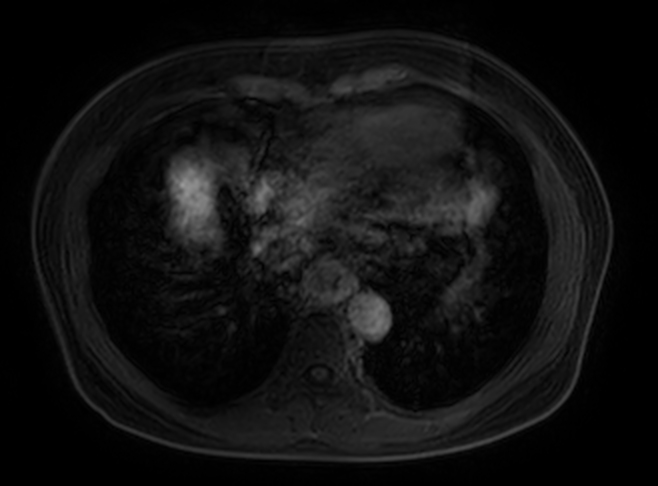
Gd-EOB-DTPA MRI, hepatobiliary phase, before liver resection: 8 axial images, cranial to caudal.
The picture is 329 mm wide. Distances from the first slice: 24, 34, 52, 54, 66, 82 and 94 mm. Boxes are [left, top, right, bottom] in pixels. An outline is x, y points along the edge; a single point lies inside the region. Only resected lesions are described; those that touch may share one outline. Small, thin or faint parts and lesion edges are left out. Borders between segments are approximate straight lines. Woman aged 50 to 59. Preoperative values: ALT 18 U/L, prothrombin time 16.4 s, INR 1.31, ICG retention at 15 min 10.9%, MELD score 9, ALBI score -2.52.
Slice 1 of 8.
Seen here: segments II, IV and VIII.
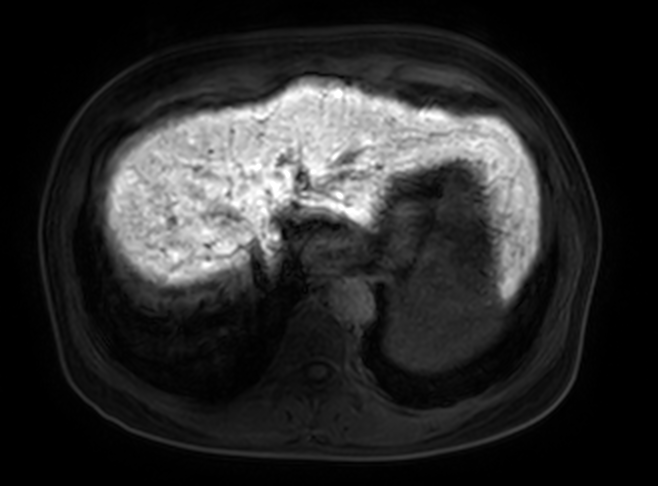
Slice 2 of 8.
Seen here: segments I, II, IV, VII and VIII.
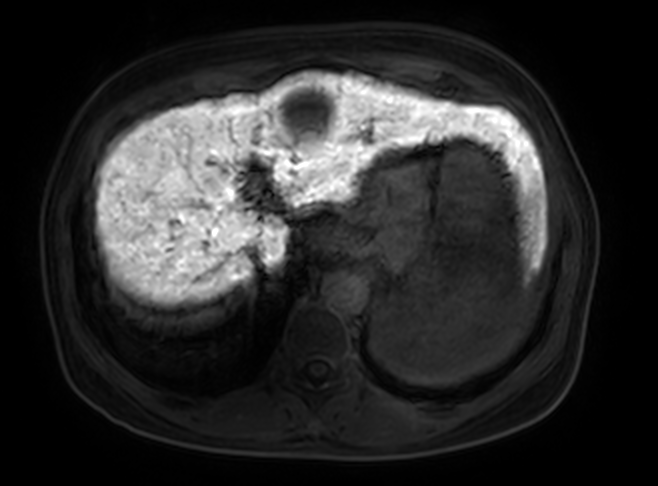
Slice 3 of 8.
Seen here: segments I, II, IV, VII and VIII. Hepatic lesion at [278, 88, 333, 137], lying in segment II, 28 mm across on this slice, hypointense relative to the liver.
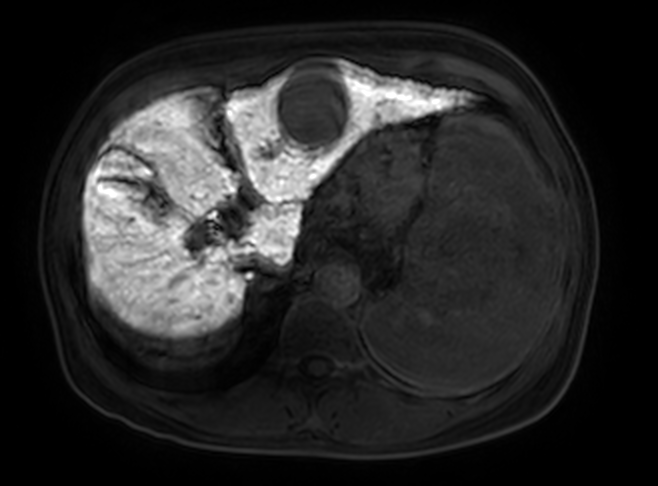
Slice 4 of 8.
Seen here: segments I, III, IV, V and VI. Hepatic lesion at [278, 60, 347, 149], located in segment III, 46 mm across on this slice, hypointense to the surrounding liver.
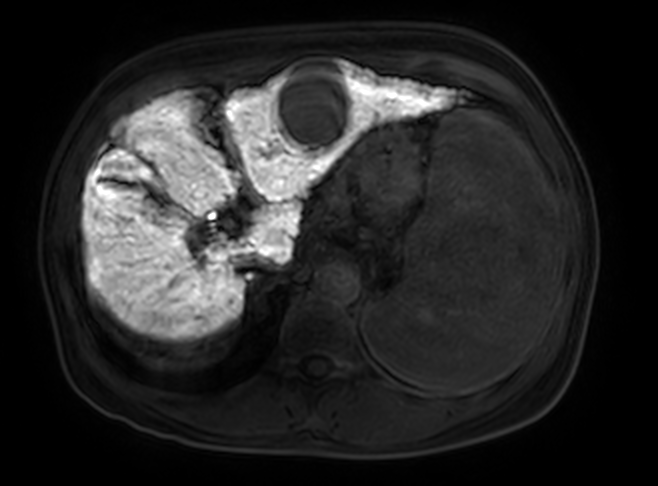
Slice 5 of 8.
Seen here: segments I, III, IV, V and VI. Hepatic lesion at [280, 60, 349, 145], located in segment III, longest diameter 44 mm here, hypointense relative to the liver.
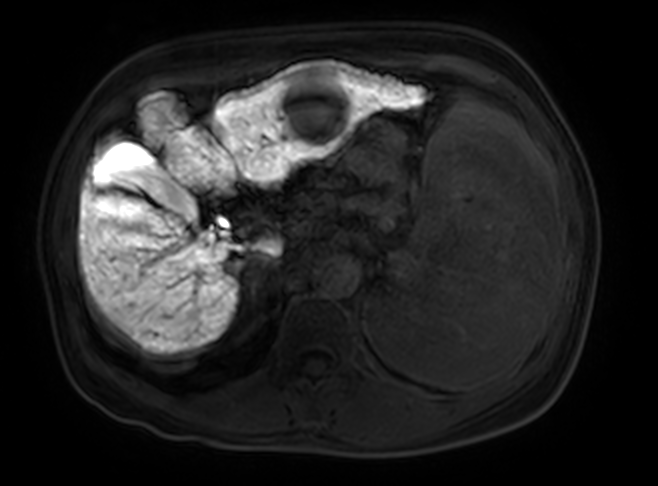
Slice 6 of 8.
Seen here: segments I, III, IV, V and VI. Hepatic lesion at [282, 78, 349, 141], lying in segment III, measuring 35 mm on this slice, hypointense relative to the liver.
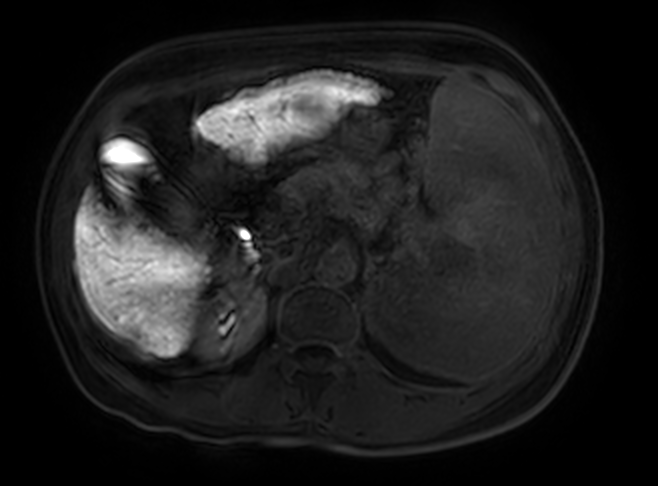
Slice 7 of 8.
Seen here: segments III, V and VI. Hepatic lesion at [296, 92, 327, 123], lying in segment III, longest diameter 16 mm here.
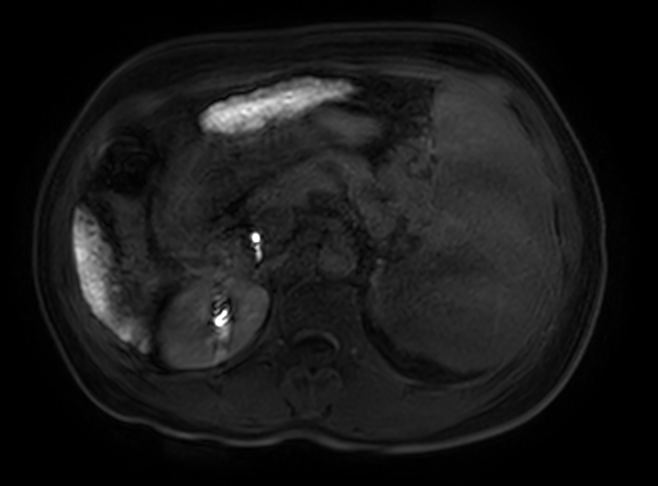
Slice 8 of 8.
Seen here: the liver.
Overall: hepatic lesion in segment III with extension into segment II, up to 46 mm across; later resected. Pathology result on record: hepatocellular carcinoma. Pathology of the surrounding liver: fibrosis or cirrhosis.
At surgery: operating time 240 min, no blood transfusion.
Outcome: post-hepatectomy liver failure, grade B/C.